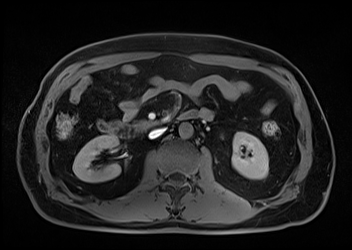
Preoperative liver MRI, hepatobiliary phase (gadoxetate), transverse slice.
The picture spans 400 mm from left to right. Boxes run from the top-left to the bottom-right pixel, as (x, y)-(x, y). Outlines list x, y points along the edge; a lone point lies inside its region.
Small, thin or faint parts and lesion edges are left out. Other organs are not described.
{"right paraspinal muscle group": "(97, 188)-(170, 220)", "left paraspinal muscle group": "(180, 188)-(251, 221)"}